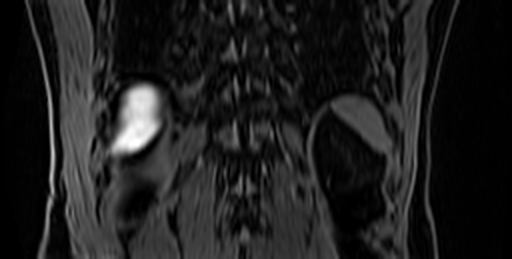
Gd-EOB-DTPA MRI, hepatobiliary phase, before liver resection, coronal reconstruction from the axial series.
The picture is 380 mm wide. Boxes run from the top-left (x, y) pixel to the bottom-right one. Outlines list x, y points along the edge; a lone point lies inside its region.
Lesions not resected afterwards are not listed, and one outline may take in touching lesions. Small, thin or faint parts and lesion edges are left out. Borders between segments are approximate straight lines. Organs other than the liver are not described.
Couinaud segment VI lies at outline 128,105 152,105 155,128 138,149 115,149 122,130 126,128. Couinaud segment VII lies at outline 133,89 150,89 155,104 128,104 128,94.